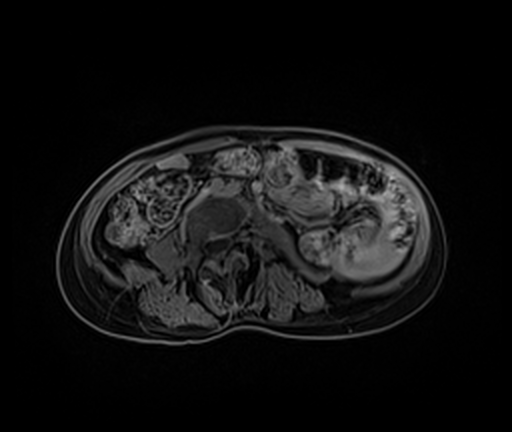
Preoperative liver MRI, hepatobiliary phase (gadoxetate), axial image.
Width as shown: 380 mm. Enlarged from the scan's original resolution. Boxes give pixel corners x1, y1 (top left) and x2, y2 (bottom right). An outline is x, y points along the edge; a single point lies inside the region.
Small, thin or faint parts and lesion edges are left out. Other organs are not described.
The paraspinal musculature lies at x1=140 y1=276 x2=217 y2=327 and x1=198 y1=280 x2=225 y2=315 and x1=250 y1=266 x2=323 y2=321.